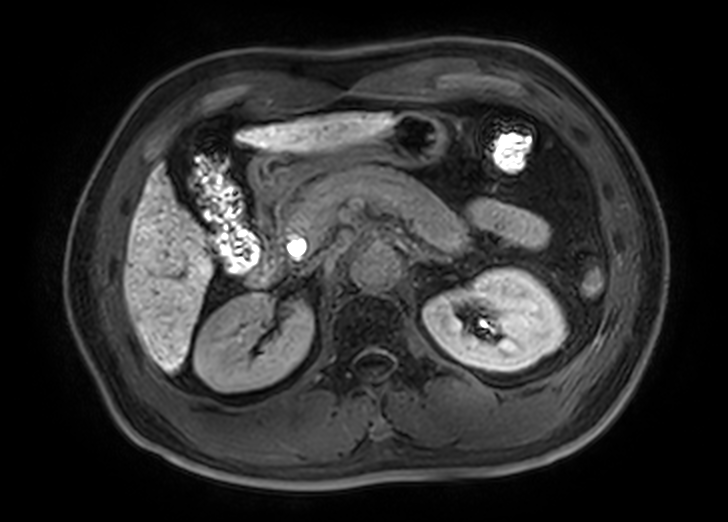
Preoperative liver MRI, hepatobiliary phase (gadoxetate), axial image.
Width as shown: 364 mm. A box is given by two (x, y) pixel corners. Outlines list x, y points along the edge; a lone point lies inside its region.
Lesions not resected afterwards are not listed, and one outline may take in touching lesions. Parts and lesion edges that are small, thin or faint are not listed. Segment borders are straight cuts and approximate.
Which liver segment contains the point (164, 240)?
Segment 5.
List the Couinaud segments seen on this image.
Segments 3, 5 and 6.
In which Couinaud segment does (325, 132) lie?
Segment 3.
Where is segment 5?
Outline (158, 168) (165, 174) (177, 205) (199, 226) (211, 271) (124, 279) (132, 222) (148, 178).
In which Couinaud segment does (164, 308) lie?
Segment 6.